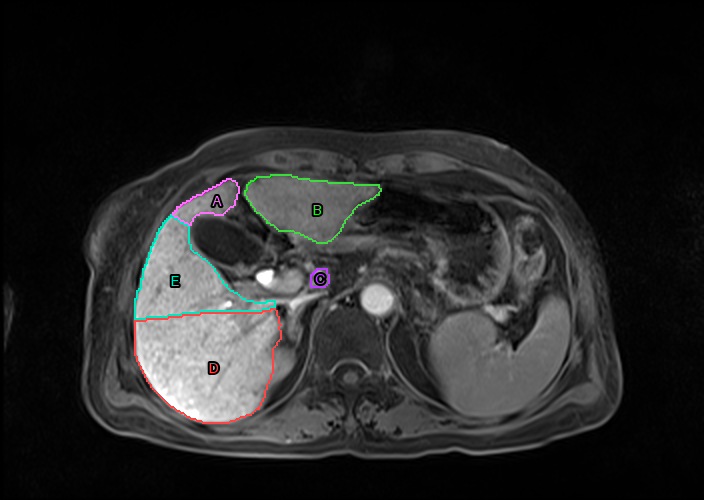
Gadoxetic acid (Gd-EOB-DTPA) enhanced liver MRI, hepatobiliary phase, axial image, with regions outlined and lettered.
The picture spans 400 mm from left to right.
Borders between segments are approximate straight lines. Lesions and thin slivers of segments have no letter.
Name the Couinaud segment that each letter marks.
A: S4
B: S3
C: S1
D: S6
E: S5